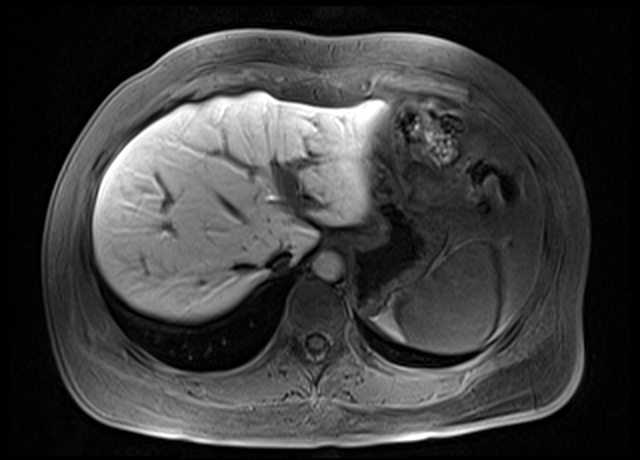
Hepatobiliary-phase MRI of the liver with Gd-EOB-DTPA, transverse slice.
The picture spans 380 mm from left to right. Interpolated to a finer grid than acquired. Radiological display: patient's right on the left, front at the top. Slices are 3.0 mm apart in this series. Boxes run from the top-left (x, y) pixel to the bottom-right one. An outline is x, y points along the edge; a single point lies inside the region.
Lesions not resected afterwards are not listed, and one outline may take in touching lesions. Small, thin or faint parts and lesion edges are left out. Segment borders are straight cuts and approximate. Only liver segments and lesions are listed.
Couinaud segment I: outline 292,220 307,224 317,232 317,241 299,257 294,257 290,248 280,241 284,226. Couinaud segment III: outline 264,94 280,102 334,110 355,108 366,102 381,104 363,156 365,211 357,221 332,225 312,215 316,200 300,177 304,164 299,159 278,161. Couinaud segment IV: outline 254,92 263,92 277,156 271,162 271,175 277,201 291,220 283,226 279,239 230,207 197,175 144,133 148,126 180,106 205,104 216,98 239,98. Couinaud segment VII is seen at outline 232,266 246,272 259,272 259,275 231,305 201,317 168,317 144,311 126,301 106,279 106,276 140,270 203,270. Couinaud segment VIII is seen at outline 142,132 197,176 230,208 277,238 279,245 261,263 203,269 140,269 104,275 96,259 92,233 98,190 118,154.
No lesion that was later resected is cut by this slice.